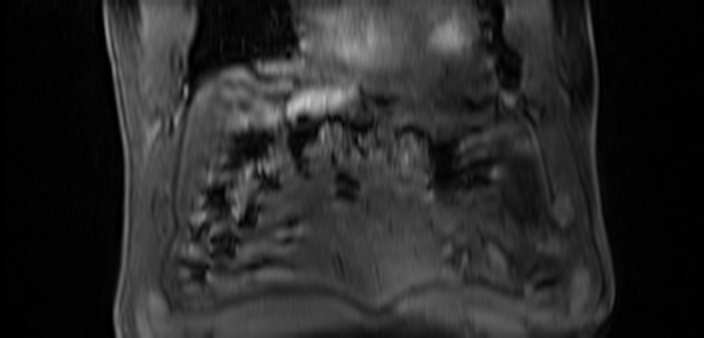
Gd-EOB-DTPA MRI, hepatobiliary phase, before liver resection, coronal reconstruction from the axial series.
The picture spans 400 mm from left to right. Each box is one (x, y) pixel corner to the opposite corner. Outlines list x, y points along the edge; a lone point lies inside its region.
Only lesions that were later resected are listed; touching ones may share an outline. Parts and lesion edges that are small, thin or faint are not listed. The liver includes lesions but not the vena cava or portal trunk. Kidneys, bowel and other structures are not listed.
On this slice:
- Liver: (288, 85) to (353, 110)
No resected lesion lies on this slice.